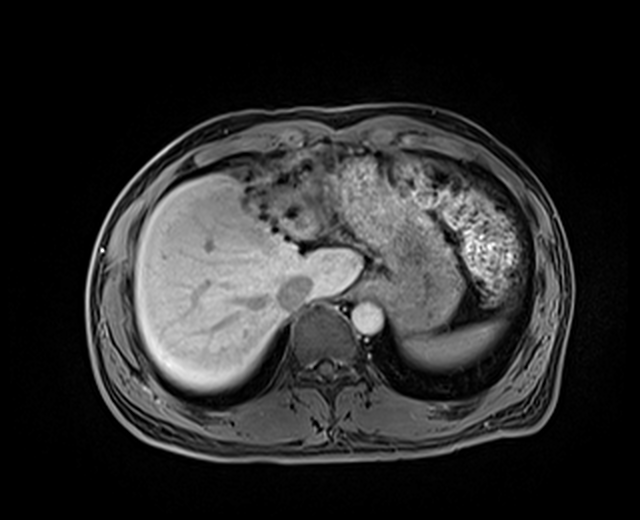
Liver MRI in the hepatobiliary phase after gadoxetic acid, axial slice.
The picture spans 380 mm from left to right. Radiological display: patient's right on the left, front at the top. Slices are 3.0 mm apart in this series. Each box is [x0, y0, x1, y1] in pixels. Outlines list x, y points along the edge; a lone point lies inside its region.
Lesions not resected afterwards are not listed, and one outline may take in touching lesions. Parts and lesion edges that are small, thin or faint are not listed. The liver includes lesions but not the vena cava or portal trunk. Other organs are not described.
{"liver": "outline 204,174 239,180 245,188 245,211 272,236 291,242 300,260 322,246 351,246 361,258 355,283 337,295 312,297 314,280 307,273 286,279 277,290 285,315 255,367 241,381 211,391 180,387 154,365 142,341 136,301 136,246 148,210 176,182", "spleen": "outline 498,320 505,322 505,329 477,353 459,363 434,365 418,359 404,347 406,340 427,342 447,338 456,332"}
No lesion that was later resected is cut by this slice.